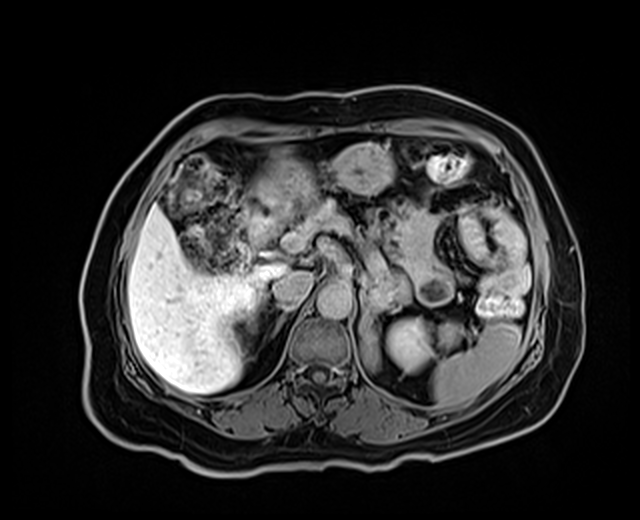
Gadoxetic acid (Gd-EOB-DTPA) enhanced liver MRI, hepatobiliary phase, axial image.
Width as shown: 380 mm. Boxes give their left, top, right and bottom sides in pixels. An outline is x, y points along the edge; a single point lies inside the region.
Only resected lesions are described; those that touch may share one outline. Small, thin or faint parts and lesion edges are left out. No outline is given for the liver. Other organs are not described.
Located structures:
- Spleen: left=436, top=326, right=519, bottom=405